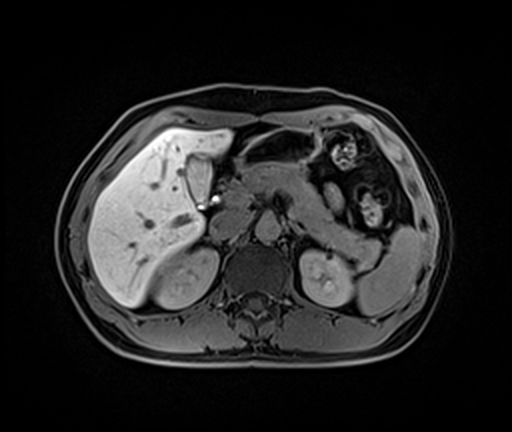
Gd-EOB-DTPA MRI, hepatobiliary phase, before liver resection, axial image.
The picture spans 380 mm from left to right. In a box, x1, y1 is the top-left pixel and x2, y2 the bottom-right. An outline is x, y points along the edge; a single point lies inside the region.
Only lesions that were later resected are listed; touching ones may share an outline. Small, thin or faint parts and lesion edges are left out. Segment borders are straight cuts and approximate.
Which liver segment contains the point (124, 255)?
Segment VI.
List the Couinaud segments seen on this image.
Segments IV, V and VI.
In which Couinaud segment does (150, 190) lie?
Segment V.
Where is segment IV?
Outline 170,130 197,130 198,132 229,130 231,132 231,141 223,151 214,153 213,155 211,153 202,153 201,151 192,151 191,153 188,153 180,145 180,142 174,137 174,134.
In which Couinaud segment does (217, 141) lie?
Segment IV.